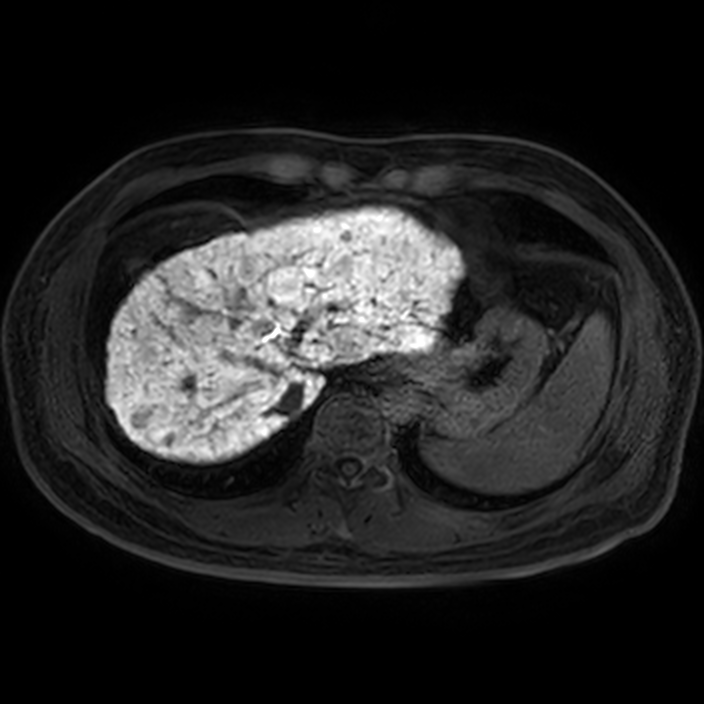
Gadoxetic acid (Gd-EOB-DTPA) enhanced liver MRI, hepatobiliary phase, axial slice.
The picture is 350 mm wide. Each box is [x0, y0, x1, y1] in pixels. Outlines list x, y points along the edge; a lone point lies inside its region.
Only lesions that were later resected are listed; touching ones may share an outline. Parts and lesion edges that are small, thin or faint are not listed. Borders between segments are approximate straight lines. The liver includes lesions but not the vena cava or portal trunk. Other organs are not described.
The liver occupies outline 364,208 397,210 459,254 461,273 449,290 447,309 433,326 429,347 376,351 359,361 316,367 325,383 307,405 302,386 290,379 269,408 281,418 279,427 225,457 162,455 128,435 106,395 108,340 114,318 140,284 172,256 220,236 253,234 294,220. Spleen: outline 592,318 605,320 607,326 605,391 571,461 555,477 523,489 488,489 438,471 426,451 432,440 469,444 517,420 538,401 550,374.